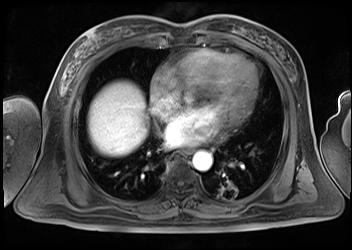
Gd-EOB-DTPA MRI, hepatobiliary phase, before liver resection, axial slice.
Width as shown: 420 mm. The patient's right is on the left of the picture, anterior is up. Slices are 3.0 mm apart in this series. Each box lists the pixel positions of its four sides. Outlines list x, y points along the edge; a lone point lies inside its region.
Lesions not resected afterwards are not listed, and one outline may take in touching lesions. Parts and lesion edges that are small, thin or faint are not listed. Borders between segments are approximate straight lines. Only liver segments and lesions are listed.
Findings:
- Segment IV (left medial section): outline (116, 82) (129, 83) (138, 90) (143, 101) (143, 117) (121, 103) (105, 90) (111, 84)
- Segment VII (right posterior section, superior): outline (136, 140) (139, 140) (135, 144) (134, 144) (133, 146) (131, 146) (125, 150) (110, 150) (109, 149) (104, 149) (100, 146) (100, 145) (113, 144) (114, 143) (120, 143) (121, 142) (128, 142) (129, 141) (135, 141)
- Segment VIII (right anterior section, superior): outline (104, 90) (121, 104) (143, 118) (142, 122) (144, 129) (140, 139) (105, 144) (99, 144) (95, 140) (90, 129) (90, 111) (97, 96)
No resected lesion lies on this slice.